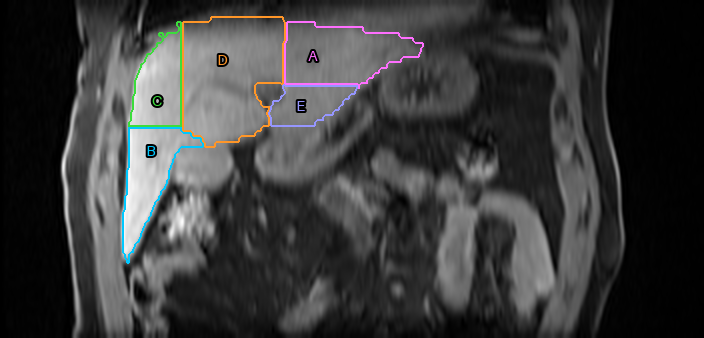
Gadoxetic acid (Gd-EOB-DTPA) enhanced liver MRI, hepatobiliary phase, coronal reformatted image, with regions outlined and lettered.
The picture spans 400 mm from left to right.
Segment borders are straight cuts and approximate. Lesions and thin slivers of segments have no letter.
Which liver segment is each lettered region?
A: segment 2
B: segment 5
C: segment 8
D: segment 4
E: segment 3